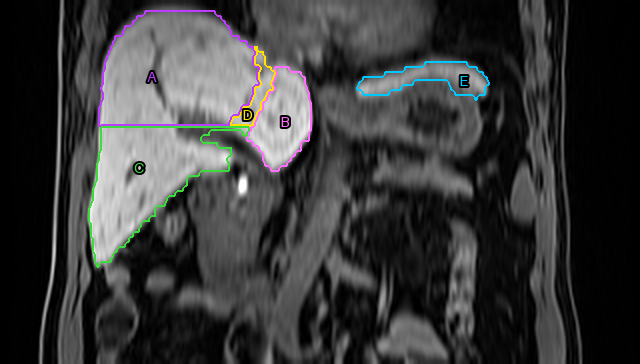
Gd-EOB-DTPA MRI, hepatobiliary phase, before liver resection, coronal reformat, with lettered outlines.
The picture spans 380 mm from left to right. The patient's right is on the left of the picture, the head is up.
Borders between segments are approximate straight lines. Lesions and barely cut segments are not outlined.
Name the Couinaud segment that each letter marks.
A: S8
B: S1
C: S5
D: S4
E: S2